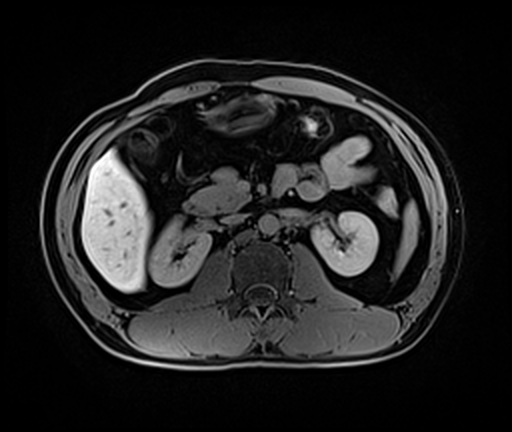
Liver MRI in the hepatobiliary phase after gadoxetic acid, axial slice.
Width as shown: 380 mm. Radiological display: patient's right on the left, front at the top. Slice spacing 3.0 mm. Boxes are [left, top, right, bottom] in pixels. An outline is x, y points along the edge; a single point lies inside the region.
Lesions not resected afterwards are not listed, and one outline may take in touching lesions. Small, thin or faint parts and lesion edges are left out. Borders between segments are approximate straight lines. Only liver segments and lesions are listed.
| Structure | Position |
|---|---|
| segment V | outline 106,152 113,152 119,165 135,182 145,204 145,217 82,217 90,170 |
| segment VI | outline 82,218 147,218 149,231 143,250 143,281 137,289 118,289 98,271 88,257 82,241 |
This slice passes through no resected lesion.